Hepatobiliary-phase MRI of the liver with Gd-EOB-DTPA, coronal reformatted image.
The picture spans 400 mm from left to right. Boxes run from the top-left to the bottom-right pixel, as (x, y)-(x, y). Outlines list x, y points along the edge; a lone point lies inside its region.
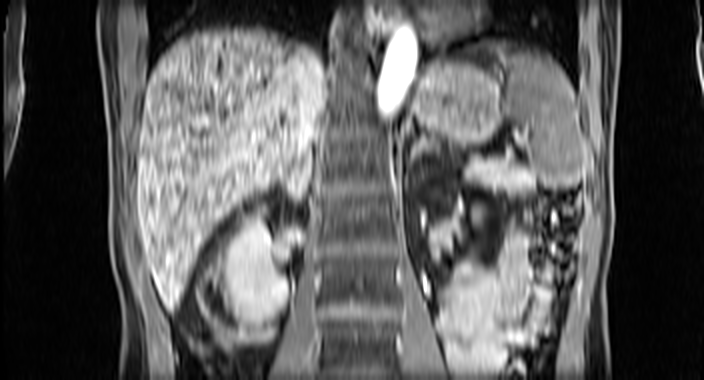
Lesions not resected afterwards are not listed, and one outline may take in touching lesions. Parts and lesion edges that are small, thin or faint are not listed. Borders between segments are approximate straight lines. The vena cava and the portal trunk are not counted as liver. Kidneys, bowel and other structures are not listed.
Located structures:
- Liver: (138, 26)-(303, 305)
- Spleen: (508, 58)-(577, 178)